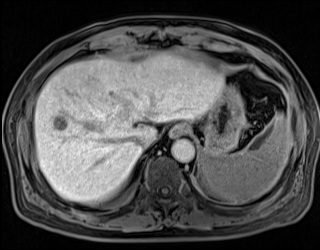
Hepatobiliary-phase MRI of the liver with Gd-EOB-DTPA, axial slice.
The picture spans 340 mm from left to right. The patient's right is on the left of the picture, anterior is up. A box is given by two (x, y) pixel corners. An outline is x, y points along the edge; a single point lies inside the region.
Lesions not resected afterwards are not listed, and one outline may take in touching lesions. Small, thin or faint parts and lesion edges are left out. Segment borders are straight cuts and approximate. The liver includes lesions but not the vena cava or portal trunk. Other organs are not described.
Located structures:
- Liver: (35, 52)-(223, 201)
- Spleen: outline (279, 112) (282, 114) (287, 129) (287, 150) (280, 171) (272, 185) (258, 195) (244, 199) (229, 199) (215, 191) (203, 176) (200, 156) (203, 154) (206, 158) (213, 160) (230, 161) (247, 152) (255, 151) (270, 137) (273, 123)
- Hepatic lesion 1: (49, 114)-(67, 130); located in segment VIII; 22 mm across on this slice; hypointense relative to the liver
- Hepatic lesion 2: (129, 53)-(148, 63); located in segment II; longest diameter 23 mm here; hypointense to the surrounding liver